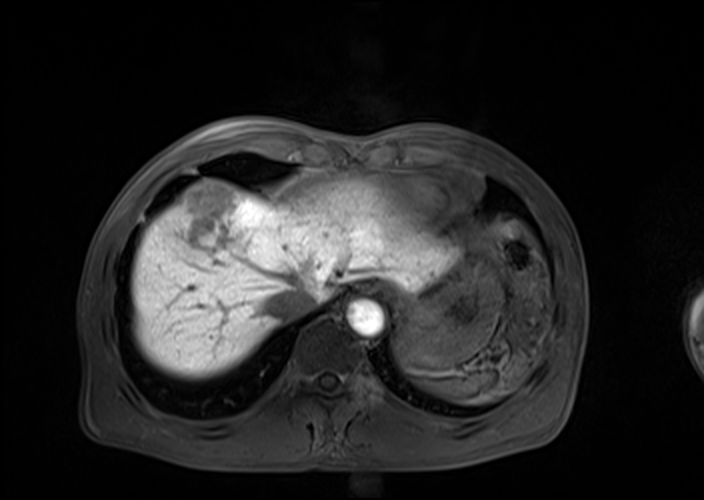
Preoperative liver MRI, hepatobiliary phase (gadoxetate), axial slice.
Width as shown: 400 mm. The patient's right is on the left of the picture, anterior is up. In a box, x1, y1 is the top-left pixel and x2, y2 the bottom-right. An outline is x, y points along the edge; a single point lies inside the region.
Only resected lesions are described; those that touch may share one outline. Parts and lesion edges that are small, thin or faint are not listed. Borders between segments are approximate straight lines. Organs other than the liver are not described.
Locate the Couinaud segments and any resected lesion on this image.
Segment I is seen at x1=308 y1=282 x2=331 y2=301. Segment II: x1=310 y1=182 x2=457 y2=291. Segment IV: outline 204,182 223,184 270,206 285,206 309,198 313,281 304,283 290,279 194,195 192,190. Segment VII: x1=136 y1=306 x2=275 y2=377. Segment VIII is seen at outline 190,192 289,278 283,291 268,297 263,305 136,309 132,278 144,234 160,214 183,202. The hepatic lesion lies at x1=186 y1=184 x2=237 y2=249, lying in segments IV and VIII, 40 mm across on this slice, darker than the surrounding parenchyma.